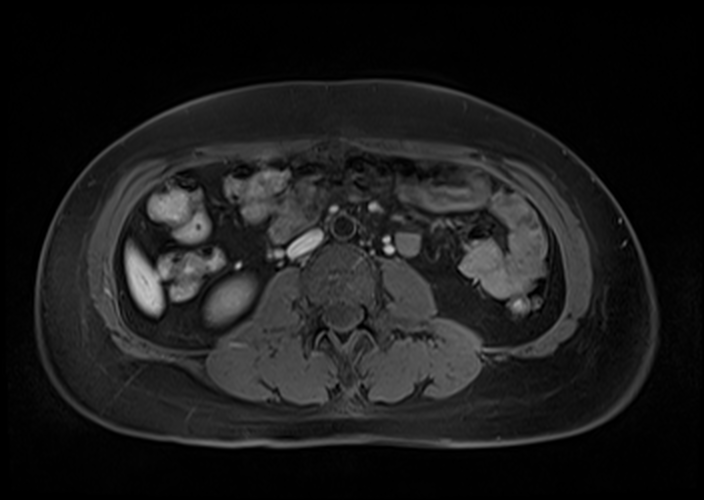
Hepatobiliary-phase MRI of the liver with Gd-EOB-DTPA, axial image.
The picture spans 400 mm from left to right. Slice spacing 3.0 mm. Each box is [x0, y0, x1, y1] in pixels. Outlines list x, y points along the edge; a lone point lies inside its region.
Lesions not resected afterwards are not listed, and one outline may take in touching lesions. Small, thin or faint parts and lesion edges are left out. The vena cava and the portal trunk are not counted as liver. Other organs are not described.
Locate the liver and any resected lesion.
The liver is seen at outline 128,244 131,244 137,250 137,253 159,284 161,311 157,315 146,309 138,301 130,285 128,268 126,267 126,246.
No lesion that was later resected is cut by this slice.